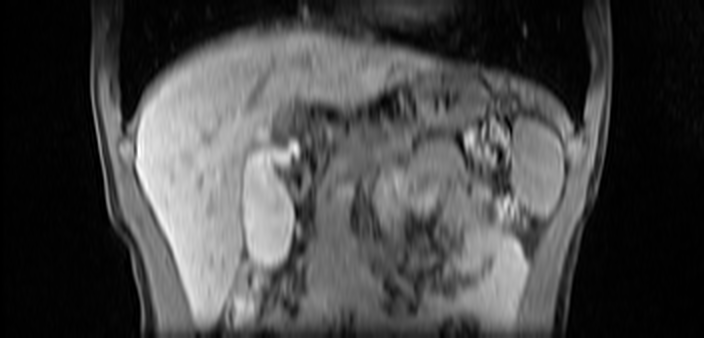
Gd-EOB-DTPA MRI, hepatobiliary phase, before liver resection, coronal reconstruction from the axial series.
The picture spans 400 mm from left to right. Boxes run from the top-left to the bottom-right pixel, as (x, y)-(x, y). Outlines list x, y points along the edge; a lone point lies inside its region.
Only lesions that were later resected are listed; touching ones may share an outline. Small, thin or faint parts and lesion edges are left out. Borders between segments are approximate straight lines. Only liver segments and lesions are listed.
{"Couinaud segment II": "(341, 74)", "Couinaud segment IV": "(289, 85)", "Couinaud segment V": "(190, 185)", "Couinaud segment VIII": "(211, 98)"}
This slice passes through no resected lesion.